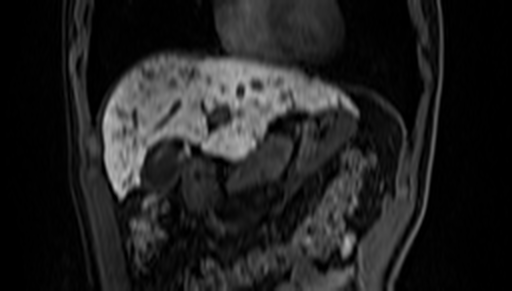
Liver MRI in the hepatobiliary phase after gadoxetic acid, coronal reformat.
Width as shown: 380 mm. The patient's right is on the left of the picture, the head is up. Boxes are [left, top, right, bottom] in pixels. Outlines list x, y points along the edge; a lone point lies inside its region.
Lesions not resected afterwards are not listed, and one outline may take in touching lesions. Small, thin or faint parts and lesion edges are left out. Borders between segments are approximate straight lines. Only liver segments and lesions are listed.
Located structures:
- Segment II: [232, 61, 357, 116]
- Segment III: [204, 117, 271, 160]
- Segment IV: outline 168,53 197,53 199,57 211,57 213,61 233,57 239,61 237,95 231,108 213,108 205,114 207,136 203,144 188,140 186,136 172,136 176,102
- Segment V: [104, 129, 171, 196]
- Segment VIII: [104, 53, 175, 128]